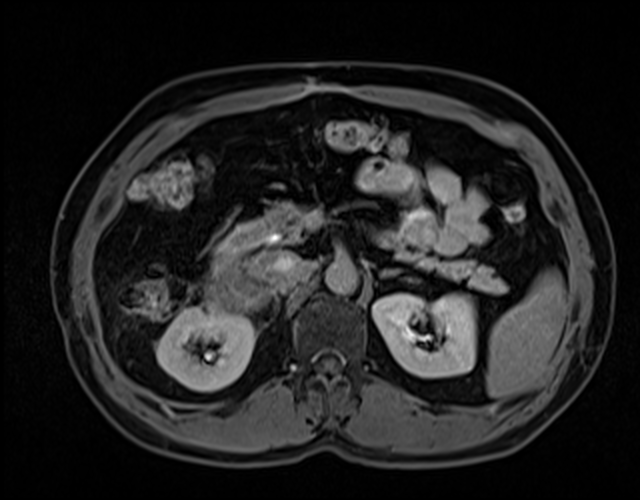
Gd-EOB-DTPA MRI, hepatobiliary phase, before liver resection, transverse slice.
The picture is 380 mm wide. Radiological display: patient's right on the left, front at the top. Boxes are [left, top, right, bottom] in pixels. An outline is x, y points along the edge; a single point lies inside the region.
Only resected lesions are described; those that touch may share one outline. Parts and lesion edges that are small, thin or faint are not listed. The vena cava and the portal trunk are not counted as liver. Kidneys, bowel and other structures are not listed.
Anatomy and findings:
- Spleen: [488, 272, 563, 395]
- Right paraspinal muscle group (erector spinae): [178, 386, 321, 449]
- Left paraspinal muscle group (erector spinae): [330, 384, 491, 455]
- Liver lesion: [204, 250, 315, 313]; measuring 69 mm on this slice